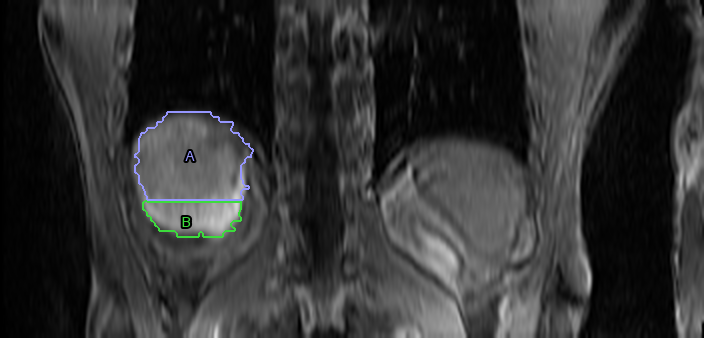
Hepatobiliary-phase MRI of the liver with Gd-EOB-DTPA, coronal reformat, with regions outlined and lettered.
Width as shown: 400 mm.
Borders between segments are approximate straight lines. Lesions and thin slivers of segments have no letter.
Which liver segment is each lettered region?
A: segment 7
B: segment 6